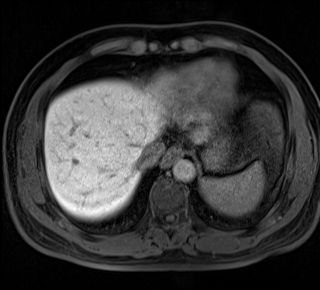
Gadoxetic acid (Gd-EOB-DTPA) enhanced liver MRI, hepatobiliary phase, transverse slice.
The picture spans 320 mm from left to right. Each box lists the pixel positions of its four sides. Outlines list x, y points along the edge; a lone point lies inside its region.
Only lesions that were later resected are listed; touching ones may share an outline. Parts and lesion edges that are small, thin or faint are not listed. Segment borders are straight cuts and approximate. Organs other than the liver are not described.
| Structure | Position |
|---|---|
| segment II (left lateral section, superior) | outline (161, 76) (168, 76) (171, 80) (162, 104) (162, 122) (156, 133) (153, 135) (143, 90) |
| segment IV (left medial section) | outline (102, 81) (124, 82) (142, 90) (153, 136) (141, 147) (141, 149) (119, 137) (60, 97) (63, 94) (78, 87) |
| segment VII (right posterior section, superior) | outline (133, 166) (138, 172) (138, 178) (131, 193) (119, 207) (104, 215) (91, 217) (74, 214) (60, 203) (52, 189) |
| segment VIII (right anterior section, superior) | outline (59, 97) (119, 138) (141, 150) (134, 165) (52, 188) (46, 167) (45, 124) (50, 106) |
This slice passes through no resected lesion.